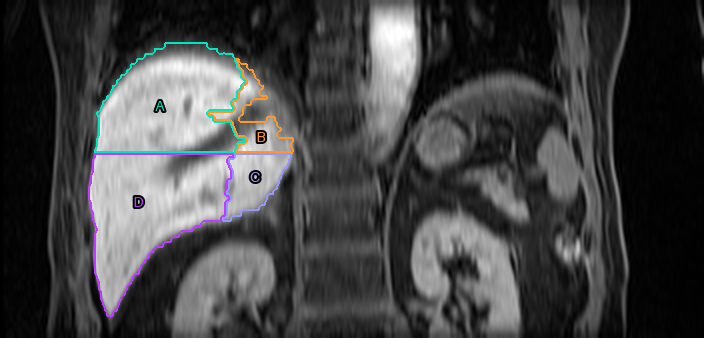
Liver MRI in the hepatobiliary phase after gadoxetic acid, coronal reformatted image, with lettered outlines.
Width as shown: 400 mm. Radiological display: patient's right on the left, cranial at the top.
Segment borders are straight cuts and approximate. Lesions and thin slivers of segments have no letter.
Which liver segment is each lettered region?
A: segment VIII (right anterior section, superior)
B: segment VII (right posterior section, superior)
C: segment VI (right posterior section, inferior)
D: segment V (right anterior section, inferior)